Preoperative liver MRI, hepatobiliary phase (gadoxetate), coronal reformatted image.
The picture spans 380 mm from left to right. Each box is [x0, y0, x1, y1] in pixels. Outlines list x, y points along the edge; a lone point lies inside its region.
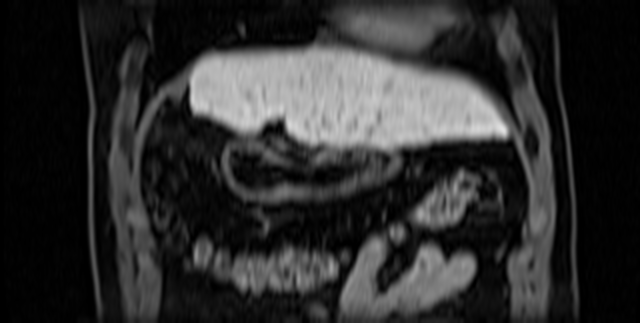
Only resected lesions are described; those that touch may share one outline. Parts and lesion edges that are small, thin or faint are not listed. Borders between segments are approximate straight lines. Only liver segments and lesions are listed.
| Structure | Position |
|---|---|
| Couinaud segment II | outline 329,50 366,50 369,56 383,56 385,61 393,61 395,66 417,66 419,71 443,71 445,76 464,76 491,102 495,115 290,115 322,79 |
| Couinaud segment III | outline 284,116 498,116 501,124 507,127 507,134 479,135 476,140 429,140 427,145 314,145 312,140 297,140 291,135 |
| Couinaud segment IV | outline 313,45 327,51 321,79 289,115 265,120 254,135 233,130 210,115 197,115 192,109 192,71 196,61 210,56 213,50 224,56 227,50 311,50 |
No lesion that was later resected is cut by this slice.